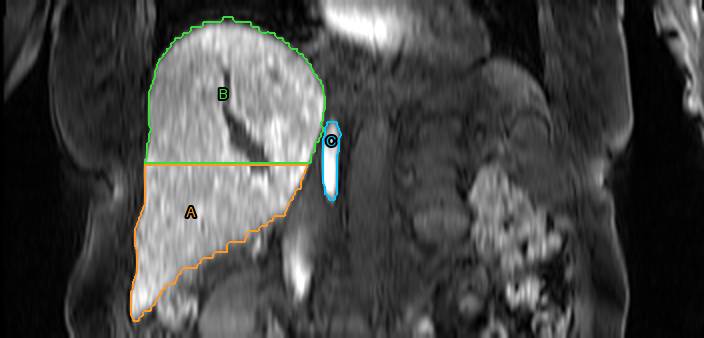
Gd-EOB-DTPA MRI, hepatobiliary phase, before liver resection, coronal reformatted image, with regions outlined and lettered.
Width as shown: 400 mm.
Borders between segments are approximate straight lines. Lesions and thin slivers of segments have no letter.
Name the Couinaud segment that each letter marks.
A: segment V (right anterior section, inferior)
B: segment VIII (right anterior section, superior)
C: segment I (caudate lobe)